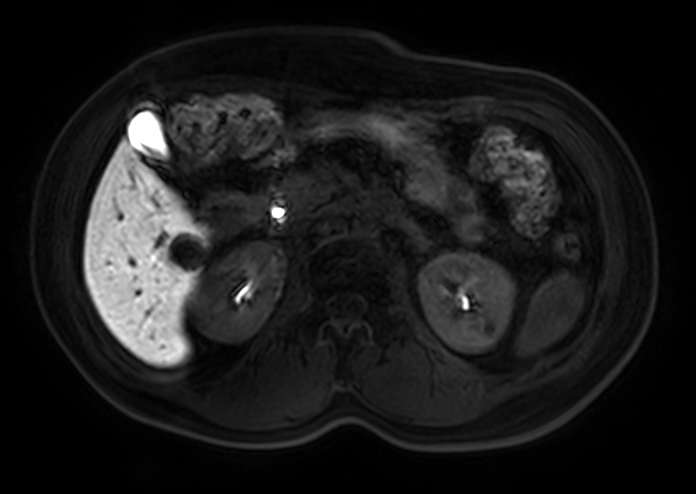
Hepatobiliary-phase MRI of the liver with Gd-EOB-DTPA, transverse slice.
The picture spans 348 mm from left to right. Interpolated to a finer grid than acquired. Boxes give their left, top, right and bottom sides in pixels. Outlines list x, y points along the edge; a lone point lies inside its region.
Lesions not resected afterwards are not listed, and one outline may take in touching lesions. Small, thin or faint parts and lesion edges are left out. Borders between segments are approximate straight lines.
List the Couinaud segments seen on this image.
Segments V and VI.
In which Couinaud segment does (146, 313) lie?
Segment VI.